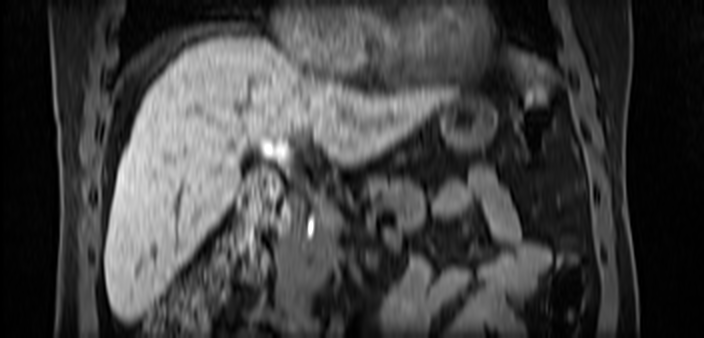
Gd-EOB-DTPA MRI, hepatobiliary phase, before liver resection, coronal reformatted image.
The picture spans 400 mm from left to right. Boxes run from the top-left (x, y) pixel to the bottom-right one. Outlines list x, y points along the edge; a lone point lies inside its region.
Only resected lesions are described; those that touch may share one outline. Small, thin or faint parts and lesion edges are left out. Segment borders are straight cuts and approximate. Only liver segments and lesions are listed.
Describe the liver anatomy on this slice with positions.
Segment II occupies outline 316,85 343,85 345,90 362,90 365,95 418,95 421,90 458,90 459,93 452,99 441,99 439,109 429,110 426,116 315,116 310,114 314,107 326,104 324,94 314,93. Segment III lies at outline 317,116 424,116 425,120 417,120 392,147 375,152 364,163 331,163 324,149 317,147 314,141. Segment IV is seen at outline 274,48 299,79 315,85 313,93 324,95 325,104 315,105 309,112 315,117 313,131 291,131 280,142 246,142 244,147 235,147 241,137 256,137 262,130 260,122 278,109. Segment V: outline 131,137 238,137 235,148 244,148 246,143 282,142 289,151 261,152 258,147 249,147 241,152 241,183 233,191 231,204 155,304 136,321 119,321 110,310 104,249 118,165. Segment VIII: outline 211,37 256,37 273,48 273,88 279,98 273,114 259,122 261,130 256,136 240,137 132,136 134,117 150,85 184,48 196,48.
No resected lesion lies on this slice.